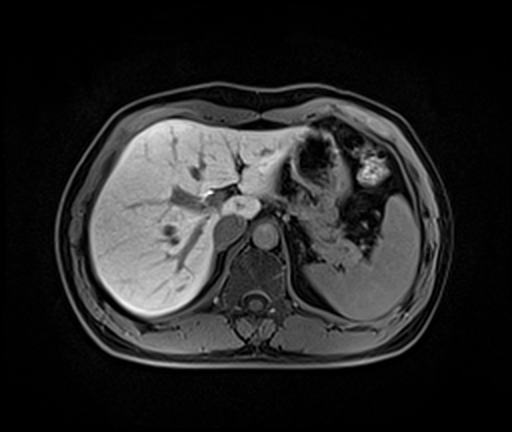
Hepatobiliary-phase MRI of the liver with Gd-EOB-DTPA, axial slice.
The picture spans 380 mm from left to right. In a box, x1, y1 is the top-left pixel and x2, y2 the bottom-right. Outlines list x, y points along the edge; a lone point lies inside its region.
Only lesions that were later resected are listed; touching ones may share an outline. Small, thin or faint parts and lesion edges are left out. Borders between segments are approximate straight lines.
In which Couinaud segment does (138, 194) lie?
Segment VIII (right anterior section, superior).
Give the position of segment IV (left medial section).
Outline 168,120 189,120 204,126 237,130 239,155 233,160 237,181 223,187 210,187 166,127 164,122.
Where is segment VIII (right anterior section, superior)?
Outline 162,122 211,188 203,199 183,189 176,189 171,201 176,206 190,210 219,212 219,219 213,229 190,231 155,227 116,227 92,223 96,202 124,150 138,134.
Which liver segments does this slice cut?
Segments I, III, IV, VII and VIII.